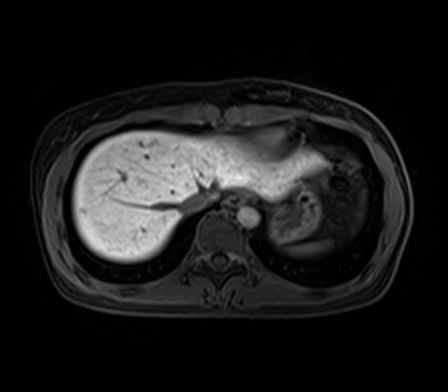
Hepatobiliary-phase MRI of the liver with Gd-EOB-DTPA, axial image.
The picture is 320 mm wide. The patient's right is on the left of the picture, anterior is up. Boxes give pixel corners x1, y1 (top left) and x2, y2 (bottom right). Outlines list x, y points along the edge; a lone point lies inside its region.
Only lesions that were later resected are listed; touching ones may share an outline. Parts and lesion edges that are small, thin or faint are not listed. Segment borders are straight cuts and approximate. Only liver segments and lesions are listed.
Segment 2 lies at (240, 165). Segment 4 lies at (199, 157). Segment 7 is seen at (121, 230). Segment 8 lies at (135, 167).